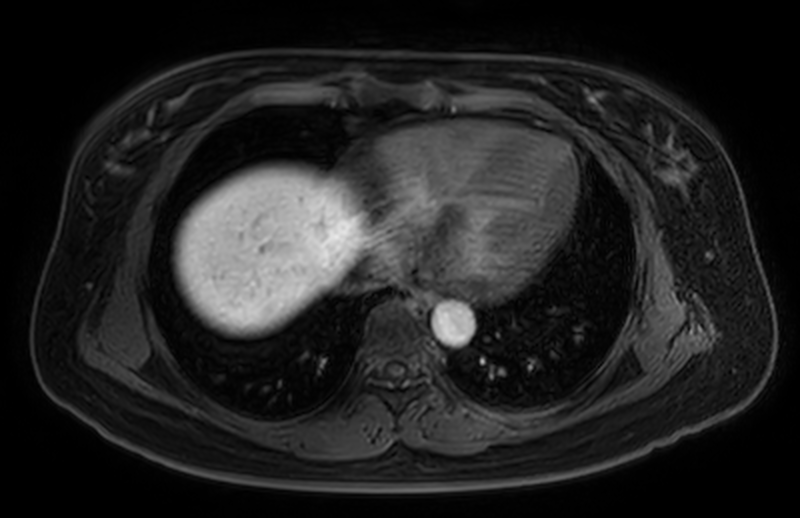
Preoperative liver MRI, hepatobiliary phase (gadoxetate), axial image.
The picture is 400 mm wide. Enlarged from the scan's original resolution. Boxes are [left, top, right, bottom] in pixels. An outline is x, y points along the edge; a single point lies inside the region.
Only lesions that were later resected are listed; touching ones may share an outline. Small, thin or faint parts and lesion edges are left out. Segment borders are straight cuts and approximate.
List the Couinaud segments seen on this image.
Segments IV, VII and VIII.
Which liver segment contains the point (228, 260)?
Segment VIII (right anterior section, superior).